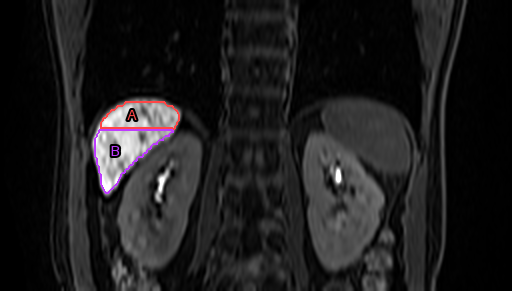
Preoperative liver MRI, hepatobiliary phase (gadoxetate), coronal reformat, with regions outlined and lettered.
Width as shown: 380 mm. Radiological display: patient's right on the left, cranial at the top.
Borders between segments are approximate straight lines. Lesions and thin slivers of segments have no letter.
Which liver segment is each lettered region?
A: S7
B: S6